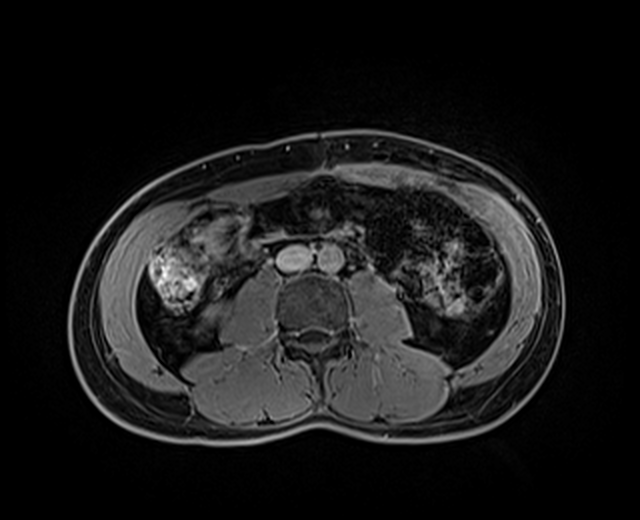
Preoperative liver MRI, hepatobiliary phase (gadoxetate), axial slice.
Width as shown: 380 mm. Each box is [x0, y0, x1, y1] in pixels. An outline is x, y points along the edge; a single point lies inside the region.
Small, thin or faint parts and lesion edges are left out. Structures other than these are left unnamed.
{"right back muscle group (paraspinal)": "outline 280,366 297,368 309,380 309,389 305,392 309,405 291,417 266,417 257,423 232,423 208,415 194,401 196,386 221,382 234,370 277,370", "left back muscle group (paraspinal)": "outline 354,360 373,360 374,364 399,368 400,372 417,374 422,378 441,378 447,382 447,395 433,413 423,417 398,419 391,413 352,417 334,407 338,390 332,383 332,374 340,364"}